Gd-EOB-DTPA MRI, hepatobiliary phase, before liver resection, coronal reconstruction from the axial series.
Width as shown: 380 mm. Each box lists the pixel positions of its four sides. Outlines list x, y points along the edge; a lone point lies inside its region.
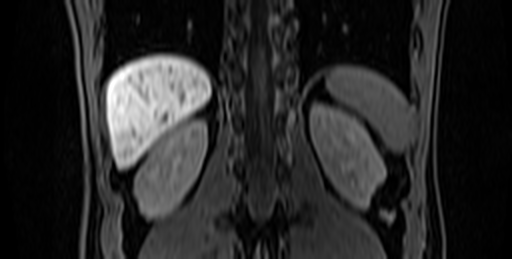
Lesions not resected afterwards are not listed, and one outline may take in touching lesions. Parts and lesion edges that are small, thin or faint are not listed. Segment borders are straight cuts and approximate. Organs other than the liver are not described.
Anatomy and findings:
- S6: left=108, top=93, right=209, bottom=169
- S7: left=108, top=57, right=209, bottom=92
This slice passes through no resected lesion.